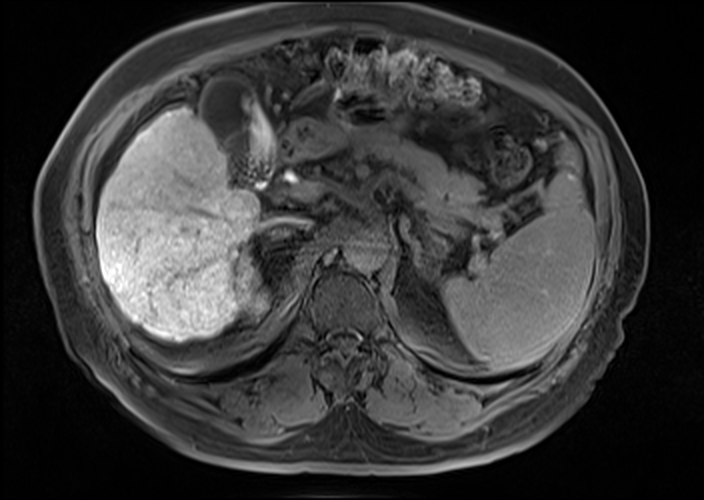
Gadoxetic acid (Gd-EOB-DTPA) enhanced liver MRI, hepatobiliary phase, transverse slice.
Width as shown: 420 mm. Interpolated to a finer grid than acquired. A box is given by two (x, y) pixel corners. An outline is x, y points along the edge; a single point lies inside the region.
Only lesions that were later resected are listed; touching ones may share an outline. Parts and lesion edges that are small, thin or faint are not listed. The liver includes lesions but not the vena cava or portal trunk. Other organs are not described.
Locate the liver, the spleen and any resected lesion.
Liver: (96, 106)-(259, 343). The spleen is seen at outline (568, 146) (581, 154) (575, 175) (593, 228) (583, 291) (561, 329) (535, 353) (507, 363) (476, 359) (454, 329) (442, 286) (450, 278) (473, 282) (488, 271) (512, 236) (548, 213) (546, 196) (552, 180) (568, 167) (560, 159).